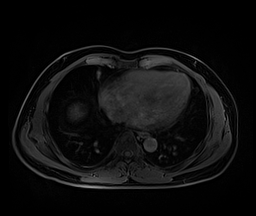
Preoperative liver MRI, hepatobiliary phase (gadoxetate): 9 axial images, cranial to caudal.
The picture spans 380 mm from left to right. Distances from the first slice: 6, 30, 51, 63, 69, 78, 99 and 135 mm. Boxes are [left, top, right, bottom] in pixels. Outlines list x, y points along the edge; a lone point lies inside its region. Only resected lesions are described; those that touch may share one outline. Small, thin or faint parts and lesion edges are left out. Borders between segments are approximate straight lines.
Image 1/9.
Cuts segment VIII. Hepatic lesion 2 at [79, 105, 86, 112], in segment VIII, longest diameter 13 mm here, hypointense to the surrounding liver.
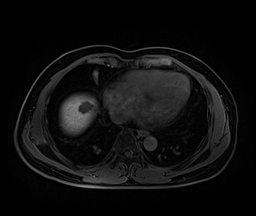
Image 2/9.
Cuts segments IV, VII and VIII. Hepatic lesion 2 at [78, 102, 93, 113], located in segment VIII, extending into segment IV, 25 mm across on this slice, darker than the surrounding parenchyma.
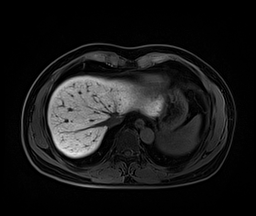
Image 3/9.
Cuts segments II, IV, VII and VIII.
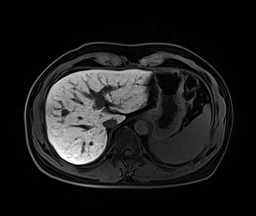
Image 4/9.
Cuts segments I, III, IV, VII and VIII.
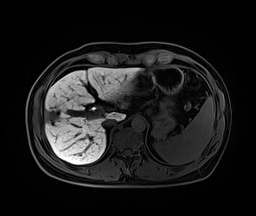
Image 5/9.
Cuts the liver. Hepatic lesion 1 at [45, 109, 61, 125], 30 mm across on this slice, hypointense relative to the liver.
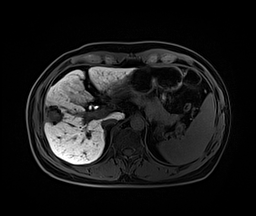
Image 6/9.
Cuts segments I, III, IV, V and VI. Hepatic lesion 1 at [43, 105, 63, 126], in segment V, longest diameter 34 mm here, hypointense relative to the liver.
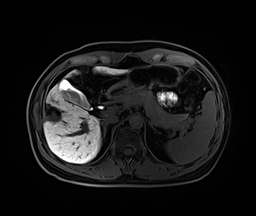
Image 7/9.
Cuts segments III, V and VI. Hepatic lesion 1 at [45, 103, 61, 121], in segment V, longest diameter 33 mm here, darker than the surrounding parenchyma.
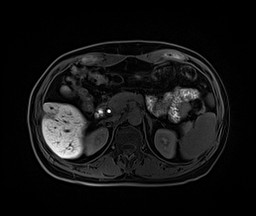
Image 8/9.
Cuts segments V and VI. Hepatic lesion 1 at [45, 114, 55, 119], located in segment V, 17 mm across on this slice, hypointense to the surrounding liver.
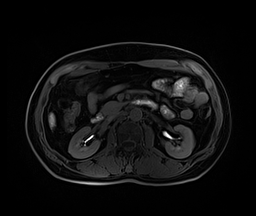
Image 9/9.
Cuts the liver.
Summary: hepatic lesion 1 in segment V, up to 38 mm across; hepatic lesion 2 in segment VIII with extension into segment IV, up to 25 mm across; later resected.